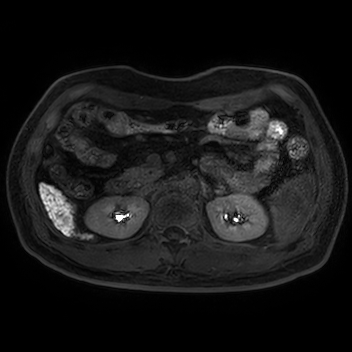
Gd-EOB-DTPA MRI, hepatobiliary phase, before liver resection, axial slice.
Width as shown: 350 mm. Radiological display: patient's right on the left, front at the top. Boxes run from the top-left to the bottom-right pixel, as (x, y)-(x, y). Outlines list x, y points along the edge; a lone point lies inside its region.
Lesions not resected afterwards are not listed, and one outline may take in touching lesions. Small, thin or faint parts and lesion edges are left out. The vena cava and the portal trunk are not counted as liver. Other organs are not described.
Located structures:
- Liver: outline (41, 184) (53, 188) (66, 199) (67, 204) (73, 215) (71, 231) (74, 237) (64, 235) (55, 227) (54, 223) (48, 217) (46, 212) (47, 209) (40, 193)
- Spleen: (274, 175)-(311, 238)
- Right back muscle group (paraspinal): (72, 239)-(172, 267)
- Left back muscle group (paraspinal): (178, 243)-(278, 271)
This slice passes through no resected lesion.